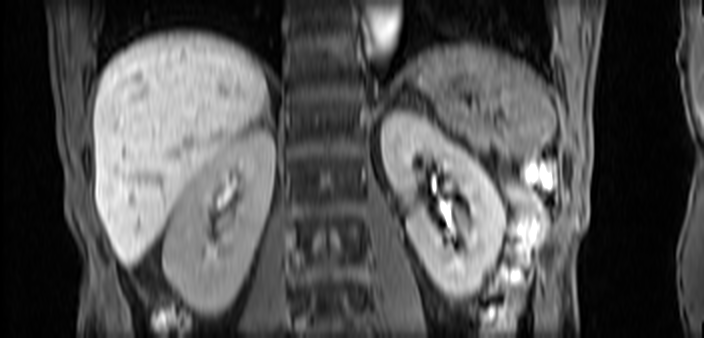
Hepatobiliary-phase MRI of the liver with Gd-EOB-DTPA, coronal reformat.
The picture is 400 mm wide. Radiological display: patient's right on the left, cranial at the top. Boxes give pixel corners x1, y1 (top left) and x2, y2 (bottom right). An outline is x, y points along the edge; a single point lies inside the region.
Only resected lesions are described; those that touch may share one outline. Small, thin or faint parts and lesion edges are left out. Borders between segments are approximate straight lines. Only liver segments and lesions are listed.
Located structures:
- Segment VI: outline 94,143 227,143 227,146 219,147 213,157 207,157 194,173 187,175 159,236 141,254 139,262 130,267 116,257 112,239 96,209
- Segment VII: outline 167,32 220,37 237,53 244,53 251,67 265,80 261,120 255,120 252,126 239,131 236,142 94,142 94,111 128,109 124,104 128,98 128,48 143,37 164,37
- Segment VIII: outline 121,53 127,53 127,98 123,101 127,109 94,110 98,85 106,64 113,58 118,58